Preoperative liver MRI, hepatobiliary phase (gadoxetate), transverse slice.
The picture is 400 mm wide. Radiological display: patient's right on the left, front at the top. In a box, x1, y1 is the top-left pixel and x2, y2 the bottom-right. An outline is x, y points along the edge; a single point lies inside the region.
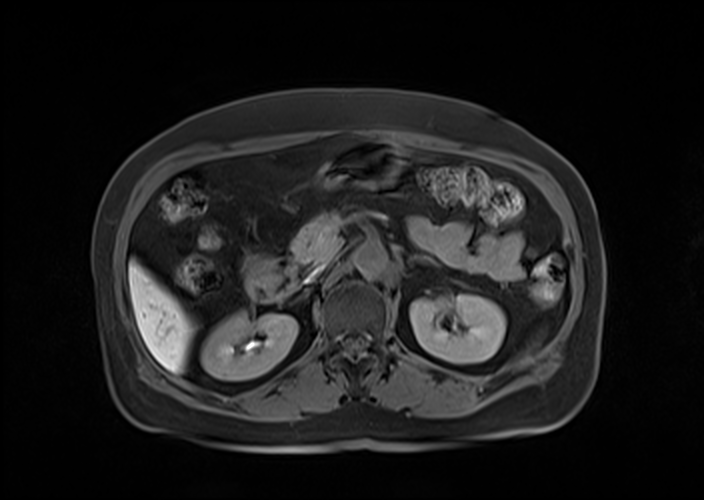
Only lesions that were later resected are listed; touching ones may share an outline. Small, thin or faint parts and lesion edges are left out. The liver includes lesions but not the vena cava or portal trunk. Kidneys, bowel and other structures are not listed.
{"liver": "outline 130,264 139,266 177,304 191,328 183,363 177,371 164,367 142,337 130,295", "right paraspinal muscle group (erector spinae)": "x1=238 y1=364 x2=345 y2=419", "left paraspinal muscle group (erector spinae)": "x1=362 y1=364 x2=473 y2=415"}
No resected lesion lies on this slice.